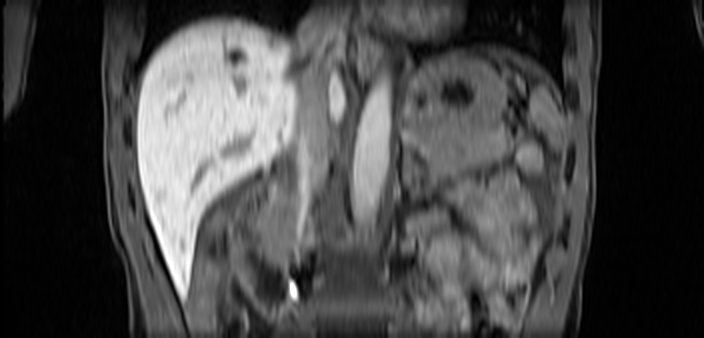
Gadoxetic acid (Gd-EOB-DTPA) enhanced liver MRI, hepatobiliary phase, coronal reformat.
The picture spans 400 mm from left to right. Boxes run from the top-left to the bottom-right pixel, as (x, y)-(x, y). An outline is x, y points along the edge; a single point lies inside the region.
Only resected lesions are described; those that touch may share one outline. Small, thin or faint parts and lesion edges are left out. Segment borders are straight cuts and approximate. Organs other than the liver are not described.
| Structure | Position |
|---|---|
| S1 | (326, 74)-(347, 120) |
| S5 | (136, 116)-(293, 200) |
| S6 | outline (146, 201) (211, 201) (195, 233) (186, 300) (180, 299) (148, 215) |
| S8 | (138, 16)-(299, 116) |
No lesion that was later resected is cut by this slice.